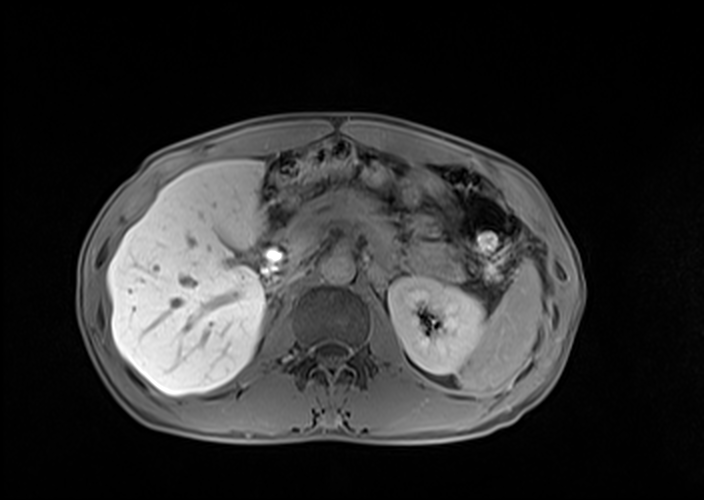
Liver MRI in the hepatobiliary phase after gadoxetic acid, transverse slice.
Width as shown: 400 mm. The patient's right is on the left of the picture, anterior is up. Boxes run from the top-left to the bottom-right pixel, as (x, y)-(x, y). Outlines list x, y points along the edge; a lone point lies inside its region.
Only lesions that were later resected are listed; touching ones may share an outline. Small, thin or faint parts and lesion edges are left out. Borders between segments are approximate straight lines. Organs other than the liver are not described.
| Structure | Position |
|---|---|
| segment IV | (227, 190) |
| segment V | (178, 246) |
| segment VI | (189, 342) |
This slice passes through no resected lesion.